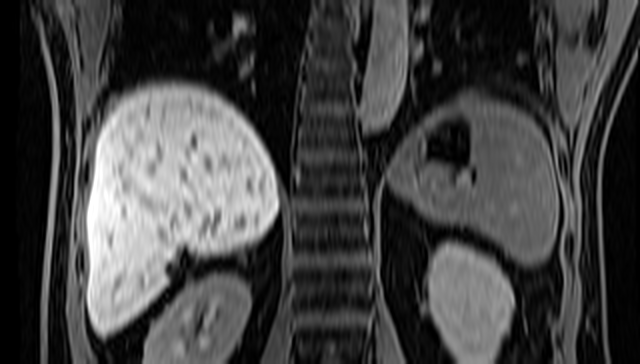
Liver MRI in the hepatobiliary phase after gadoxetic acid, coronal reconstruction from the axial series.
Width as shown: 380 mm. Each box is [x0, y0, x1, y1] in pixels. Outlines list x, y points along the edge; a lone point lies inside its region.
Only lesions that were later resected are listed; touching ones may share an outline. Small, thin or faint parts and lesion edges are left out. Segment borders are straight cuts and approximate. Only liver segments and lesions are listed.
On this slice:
- Segment V (right anterior section, inferior): outline 89,207 119,207 119,216 115,223 117,231 113,233 113,241 107,249 107,266 103,276 89,294 88,307 88,284 90,281
- Segment VI (right posterior section, inferior): outline 120,207 277,210 256,242 247,242 232,252 213,252 210,257 177,252 165,269 165,286 147,307 114,333 97,333 90,317 90,294 108,266 108,249 118,231
- Segment VII (right posterior section, superior): [118, 81, 277, 206]
- Segment VIII (right anterior section, superior): outline 139,86 145,86 149,92 149,99 135,122 129,140 123,147 123,155 117,163 121,193 119,206 90,206 96,175 98,142 106,122 118,102 131,91 136,91